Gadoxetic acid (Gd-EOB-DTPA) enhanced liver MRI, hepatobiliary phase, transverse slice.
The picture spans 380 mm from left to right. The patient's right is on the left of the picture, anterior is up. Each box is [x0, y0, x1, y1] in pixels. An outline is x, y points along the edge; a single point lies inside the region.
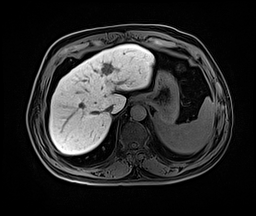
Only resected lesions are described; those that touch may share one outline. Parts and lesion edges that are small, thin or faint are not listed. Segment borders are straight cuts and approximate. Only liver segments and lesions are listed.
Anatomy and findings:
- Segment 1: [112, 94, 125, 114]
- Segment 2: outline 123,44 134,44 140,47 146,48 153,55 154,62 151,68 151,78 149,83 143,88 134,89 130,91 116,89 113,90 95,56 95,55 105,50 117,47
- Segment 4: outline 94,55 107,82 112,89 113,98 57,85 59,81 72,69
- Segment 7: outline 104,111 106,111 110,115 111,120 104,138 96,146 92,147 87,151 79,153 65,153 60,151 55,146 51,137 49,128
- Segment 8: outline 57,86 113,99 111,104 103,111 49,127 50,106 53,94 56,90
- Lesion: [101, 63, 113, 75]; lying in segment 2; 21 mm across on this slice; darker than the surrounding parenchyma